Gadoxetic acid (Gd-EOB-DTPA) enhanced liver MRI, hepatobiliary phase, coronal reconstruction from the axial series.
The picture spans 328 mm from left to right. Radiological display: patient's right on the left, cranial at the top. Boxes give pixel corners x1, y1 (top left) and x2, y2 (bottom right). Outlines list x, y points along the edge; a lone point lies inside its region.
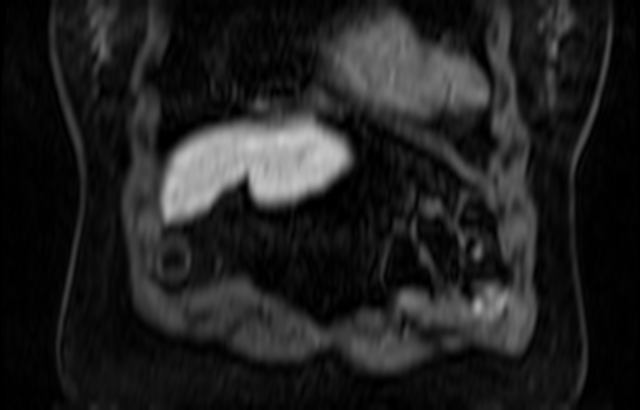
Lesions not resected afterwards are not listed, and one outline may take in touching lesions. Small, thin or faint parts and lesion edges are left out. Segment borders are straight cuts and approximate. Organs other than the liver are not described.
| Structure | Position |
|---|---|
| segment 2 | (316, 140) |
| segment 3 | (276, 184) |
| segment 4 | (203, 163) |